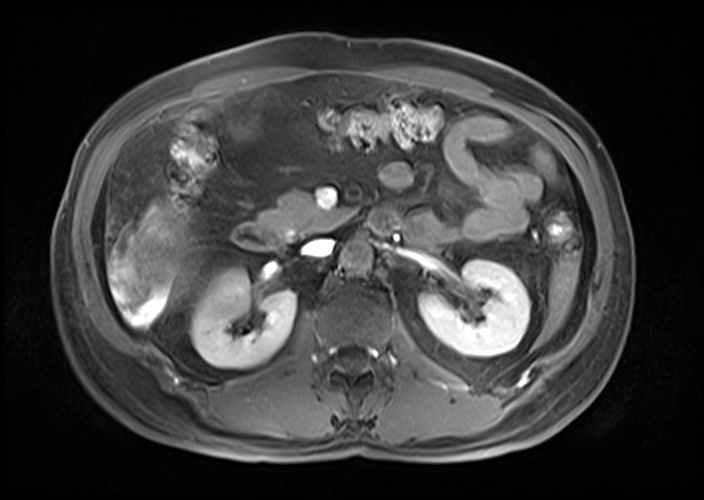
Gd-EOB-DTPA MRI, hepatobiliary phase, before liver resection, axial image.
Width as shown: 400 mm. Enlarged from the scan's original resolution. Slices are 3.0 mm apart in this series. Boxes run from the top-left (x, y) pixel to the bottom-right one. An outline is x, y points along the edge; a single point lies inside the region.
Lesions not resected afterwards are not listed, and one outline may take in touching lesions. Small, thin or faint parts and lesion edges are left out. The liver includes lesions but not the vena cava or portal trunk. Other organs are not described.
The liver occupies (108, 204) to (201, 329). Spleen: outline 566,256 577,258 575,289 555,333 541,347 536,347 534,340 542,333 550,313 552,270. Right paraspinal muscle group: (210, 376) to (347, 439). The left paraspinal muscle group is seen at (360, 386) to (497, 441). Lesion: (108, 204) to (191, 329), 73 mm across on this slice.